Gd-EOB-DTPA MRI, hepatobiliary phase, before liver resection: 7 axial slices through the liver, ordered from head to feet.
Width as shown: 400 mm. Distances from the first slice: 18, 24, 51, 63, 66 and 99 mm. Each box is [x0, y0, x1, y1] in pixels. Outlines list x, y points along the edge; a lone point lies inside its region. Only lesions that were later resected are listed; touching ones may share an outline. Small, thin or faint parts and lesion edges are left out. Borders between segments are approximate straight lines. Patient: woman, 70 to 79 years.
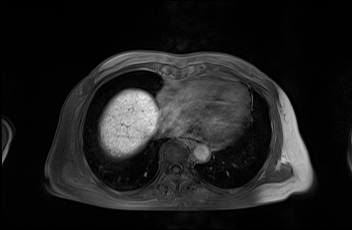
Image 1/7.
Seen here: the liver.
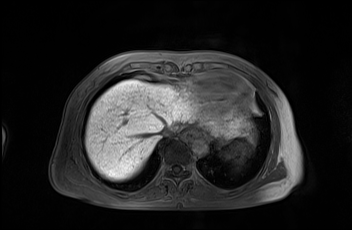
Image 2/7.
Seen here: the liver.
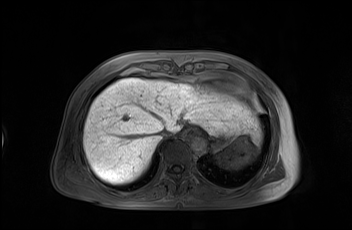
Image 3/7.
Seen here: the liver.
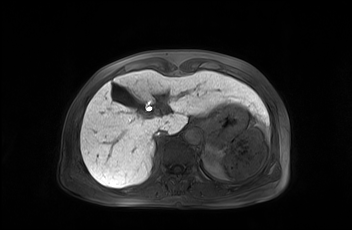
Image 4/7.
Seen here: the liver.
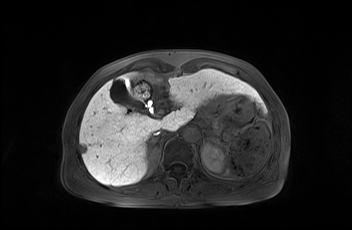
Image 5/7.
Seen here: the liver. Lesion at [79, 143, 87, 153], measuring 13 mm on this slice, hypointense to the surrounding liver.
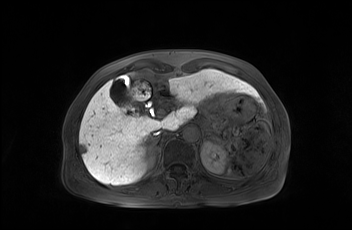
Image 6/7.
Seen here: the liver. Lesion at [79, 143, 87, 153], measuring 13 mm on this slice, hypointense relative to the liver.
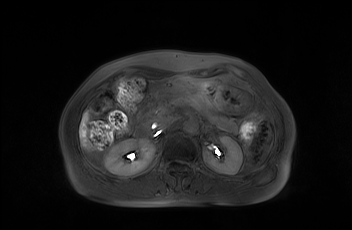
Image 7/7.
Seen here: segment VI.
Overall: lesion, up to 13 mm across; later resected. Histology of the resected specimen: hepatocellular carcinoma. Pathology of the surrounding liver: fibrosis or cirrhosis.